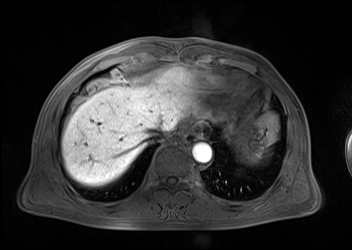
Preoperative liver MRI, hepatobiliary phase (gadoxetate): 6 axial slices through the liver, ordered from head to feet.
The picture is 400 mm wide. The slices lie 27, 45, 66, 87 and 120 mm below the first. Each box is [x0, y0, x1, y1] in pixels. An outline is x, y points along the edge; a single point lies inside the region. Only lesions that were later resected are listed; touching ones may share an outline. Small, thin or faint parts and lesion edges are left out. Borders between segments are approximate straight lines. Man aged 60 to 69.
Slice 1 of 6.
Cuts Couinaud segments II, IV, VII and VIII.
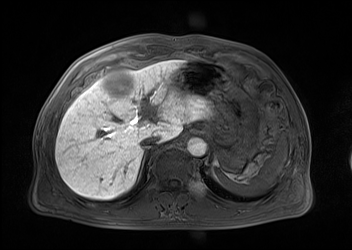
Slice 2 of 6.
Cuts Couinaud segments I, II, IV, VII and VIII. Liver lesion at [100, 71, 136, 97], located in Couinaud segment IV, longest diameter 42 mm here, darker than the surrounding parenchyma.
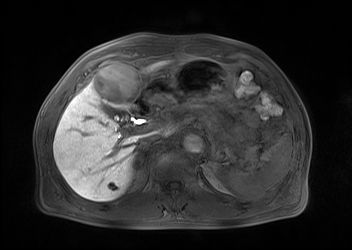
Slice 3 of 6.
Cuts Couinaud segments III, IV, V and VI. Liver lesion at [94, 63, 141, 103], lying in Couinaud segment IV, 56 mm across on this slice, hypointense relative to the liver.
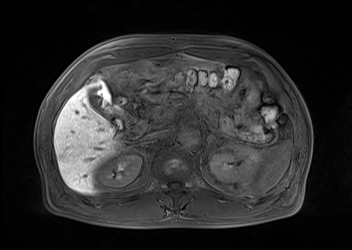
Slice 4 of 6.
Cuts Couinaud segments V and VI.
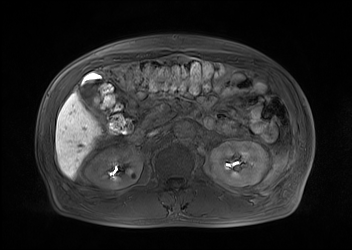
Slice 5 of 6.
Cuts Couinaud segments V and VI.
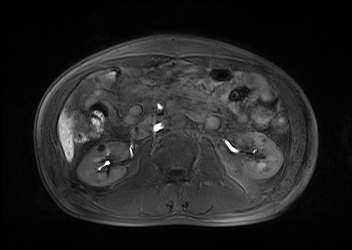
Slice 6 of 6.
Cuts the liver.
Summary: liver lesion in Couinaud segment IV, up to 57 mm across; later resected. Histology of the resected specimen: hepatocellular carcinoma. Pathology of the surrounding liver: fibrosis or cirrhosis.